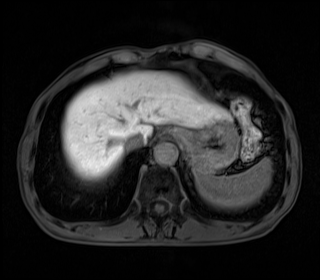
Hepatobiliary-phase MRI of the liver with Gd-EOB-DTPA: 6 axial images, cranial to caudal.
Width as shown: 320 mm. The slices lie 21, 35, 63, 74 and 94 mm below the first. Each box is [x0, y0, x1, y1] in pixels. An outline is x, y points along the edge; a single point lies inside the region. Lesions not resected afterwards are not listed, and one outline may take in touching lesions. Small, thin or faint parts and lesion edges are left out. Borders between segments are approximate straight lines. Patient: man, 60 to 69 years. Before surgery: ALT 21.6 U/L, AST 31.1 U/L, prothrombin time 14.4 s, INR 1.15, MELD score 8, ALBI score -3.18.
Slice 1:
Cuts segments I, II, IV, VII and VIII.
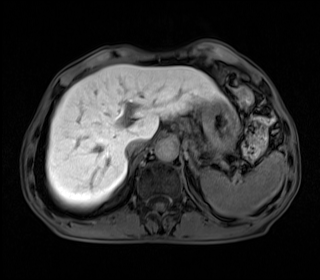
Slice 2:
Cuts segments I, III, IV, VII and VIII.
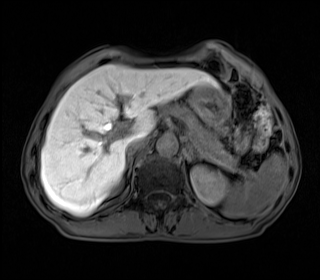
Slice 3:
Cuts segments I, III, IV, V and VI.
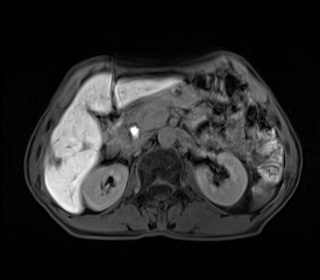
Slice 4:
Cuts segments III, IV, V and VI. Hepatic lesion at [44, 145, 61, 170], located in segment VI, longest diameter 27 mm here, hypointense to the surrounding liver.
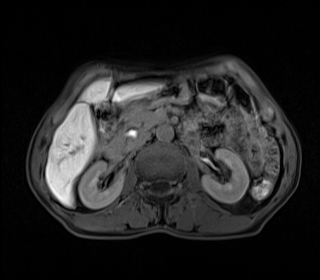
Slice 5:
Cuts segments III, IV, V and VI.
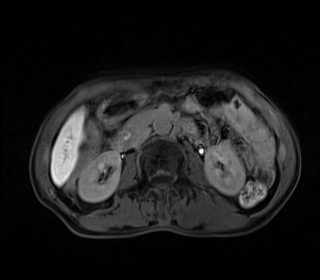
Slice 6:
Cuts the liver.
Summary: hepatic lesion in segment VI, up to 29 mm across; later resected. Pathology result on record: hepatocellular carcinoma. Pathology of the surrounding liver: fibrosis or cirrhosis.
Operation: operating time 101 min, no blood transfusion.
No post-hepatectomy liver failure of grade B or C was recorded.